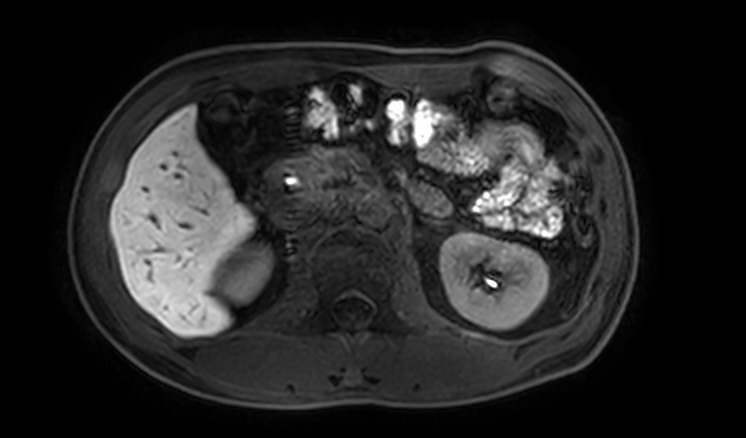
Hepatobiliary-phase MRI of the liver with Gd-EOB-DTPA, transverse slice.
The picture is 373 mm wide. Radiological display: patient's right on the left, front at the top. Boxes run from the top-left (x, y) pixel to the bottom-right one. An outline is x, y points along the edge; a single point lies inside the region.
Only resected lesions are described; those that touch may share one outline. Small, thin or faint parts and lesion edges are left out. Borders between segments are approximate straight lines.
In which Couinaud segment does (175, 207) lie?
Segment V (right anterior section, inferior).
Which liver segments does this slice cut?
Segments IV, V and VI.
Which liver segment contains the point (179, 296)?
Segment VI (right posterior section, inferior).